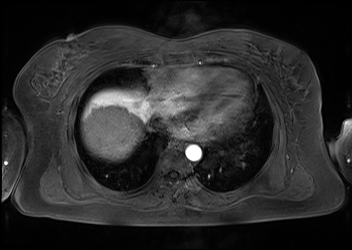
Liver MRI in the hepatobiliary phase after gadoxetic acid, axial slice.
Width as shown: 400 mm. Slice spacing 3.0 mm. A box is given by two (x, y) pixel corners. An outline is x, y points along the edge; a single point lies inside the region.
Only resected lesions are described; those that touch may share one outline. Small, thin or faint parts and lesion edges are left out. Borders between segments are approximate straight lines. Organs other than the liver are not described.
S4: outline (125, 90) (132, 91) (133, 92) (135, 92) (136, 93) (138, 93) (139, 94) (142, 95) (149, 105) (149, 107) (150, 108) (150, 115) (149, 115) (129, 95) (129, 94). S7 occupies outline (85, 114) (134, 121) (143, 126) (143, 131) (136, 144) (127, 153) (121, 156) (107, 156) (93, 150) (86, 144) (84, 139) (85, 132) (83, 129). S8 occupies outline (106, 90) (124, 90) (149, 116) (146, 122) (143, 125) (134, 120) (85, 113) (91, 99) (98, 93). Lesion: outline (104, 106) (126, 107) (142, 121) (143, 131) (140, 138) (125, 154) (118, 156) (102, 154) (93, 150) (85, 142) (83, 125) (86, 115) (92, 109), in S7 with extension into S8, measuring 70 mm on this slice, hypointense relative to the liver.